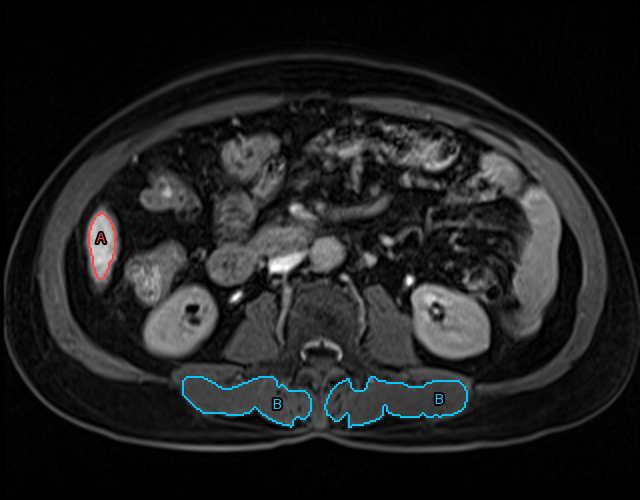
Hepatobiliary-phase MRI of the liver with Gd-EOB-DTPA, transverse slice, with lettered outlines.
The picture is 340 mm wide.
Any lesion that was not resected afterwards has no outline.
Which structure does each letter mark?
A: liver
B: paraspinal muscle group (erector spinae)